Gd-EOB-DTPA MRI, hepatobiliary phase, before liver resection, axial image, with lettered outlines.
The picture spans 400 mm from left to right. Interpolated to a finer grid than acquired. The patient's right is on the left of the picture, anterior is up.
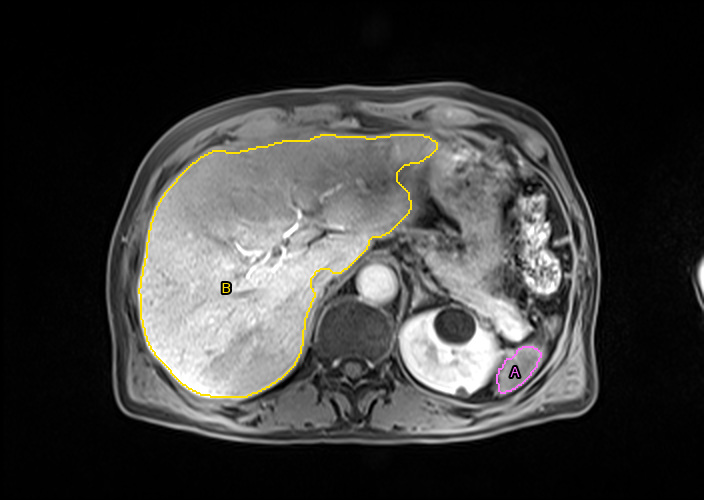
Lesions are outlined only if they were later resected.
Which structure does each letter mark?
A: spleen
B: liver